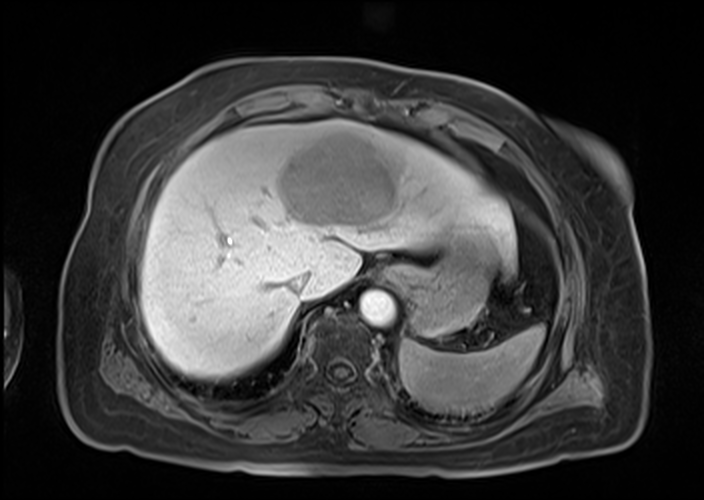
Preoperative liver MRI, hepatobiliary phase (gadoxetate), axial image.
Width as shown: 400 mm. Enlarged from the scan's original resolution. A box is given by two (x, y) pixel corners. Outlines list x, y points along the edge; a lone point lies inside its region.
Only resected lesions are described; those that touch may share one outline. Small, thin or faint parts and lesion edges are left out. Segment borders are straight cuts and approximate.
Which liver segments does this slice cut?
Segments I, II, IV, VII and VIII.
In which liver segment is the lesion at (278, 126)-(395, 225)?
Segment II with extension into segment IV.
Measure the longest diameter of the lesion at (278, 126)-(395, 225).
About 68 mm.
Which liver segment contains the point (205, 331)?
Segment VII (right posterior section, superior).
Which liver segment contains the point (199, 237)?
Segment VIII (right anterior section, superior).
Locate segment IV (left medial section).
Outline (318, 120) (333, 120) (329, 126) (329, 225) (327, 243) (306, 259) (186, 158) (210, 140) (236, 128) (307, 124).